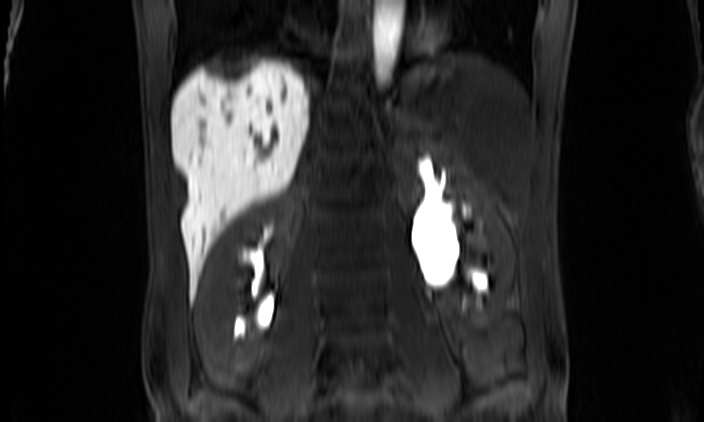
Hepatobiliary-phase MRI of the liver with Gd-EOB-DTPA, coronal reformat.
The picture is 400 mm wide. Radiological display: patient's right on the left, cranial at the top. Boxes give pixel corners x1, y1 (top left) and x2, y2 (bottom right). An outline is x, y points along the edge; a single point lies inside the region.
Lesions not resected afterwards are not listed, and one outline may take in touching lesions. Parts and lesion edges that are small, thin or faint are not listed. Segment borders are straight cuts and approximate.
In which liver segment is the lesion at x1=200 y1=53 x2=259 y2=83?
Segment VII.
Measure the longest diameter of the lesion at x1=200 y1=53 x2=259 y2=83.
About 34 mm.
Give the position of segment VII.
Outline 213,53 258,53 261,58 278,58 303,80 307,91 305,135 295,159 295,173 183,173 176,167 172,151 174,133 170,125 174,96 184,80 202,67 200,59 210,58.
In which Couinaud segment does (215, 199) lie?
Segment VI.
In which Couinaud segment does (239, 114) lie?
Segment VII.
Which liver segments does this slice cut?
Segments VI and VII.
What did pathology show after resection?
Teratoma.